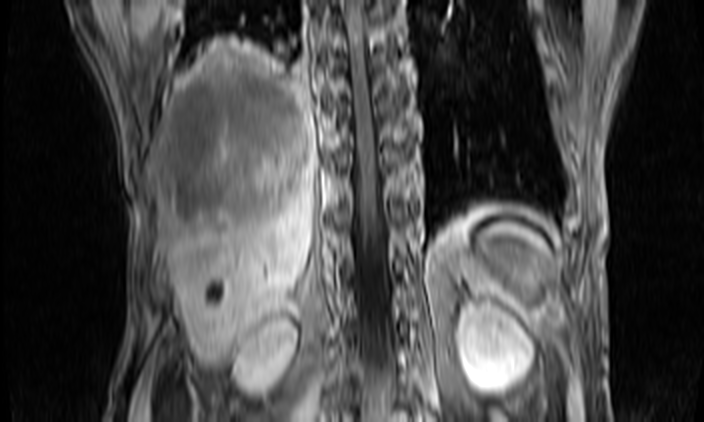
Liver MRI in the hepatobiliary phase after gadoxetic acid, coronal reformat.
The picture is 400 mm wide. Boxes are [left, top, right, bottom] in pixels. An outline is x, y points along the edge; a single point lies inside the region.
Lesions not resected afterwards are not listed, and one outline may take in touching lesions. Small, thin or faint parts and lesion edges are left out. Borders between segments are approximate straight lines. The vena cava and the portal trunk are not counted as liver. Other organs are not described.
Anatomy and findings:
- Liver: [148, 42, 317, 368]
- Spleen: outline 485,243 508,243 513,249 515,257 520,258 527,269 532,269 537,278 533,280 532,284 527,284 525,279 515,279 512,273 509,273 506,268 501,268 490,257 490,254 484,251
- Liver lesion: [158, 47, 309, 263]; in S7; measuring 130 mm on this slice